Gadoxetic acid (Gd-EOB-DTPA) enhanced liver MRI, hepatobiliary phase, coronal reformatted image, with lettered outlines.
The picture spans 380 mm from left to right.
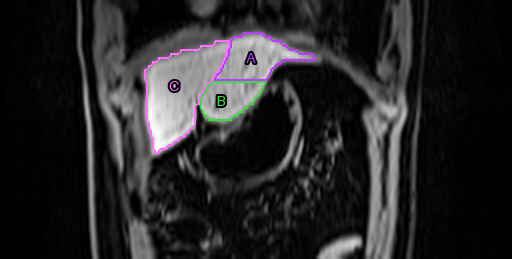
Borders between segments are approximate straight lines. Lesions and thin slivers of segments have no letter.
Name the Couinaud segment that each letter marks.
A: segment II
B: segment III
C: segment IV